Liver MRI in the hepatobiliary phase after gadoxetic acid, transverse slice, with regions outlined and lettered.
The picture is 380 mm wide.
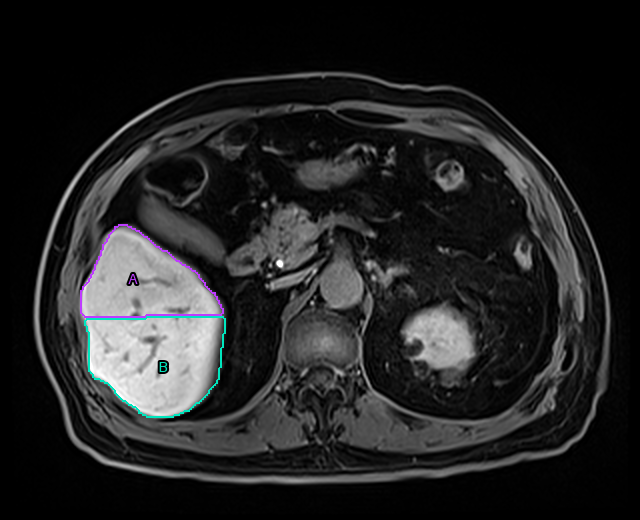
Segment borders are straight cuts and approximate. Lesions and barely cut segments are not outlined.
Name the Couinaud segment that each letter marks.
A: segment V
B: segment VI